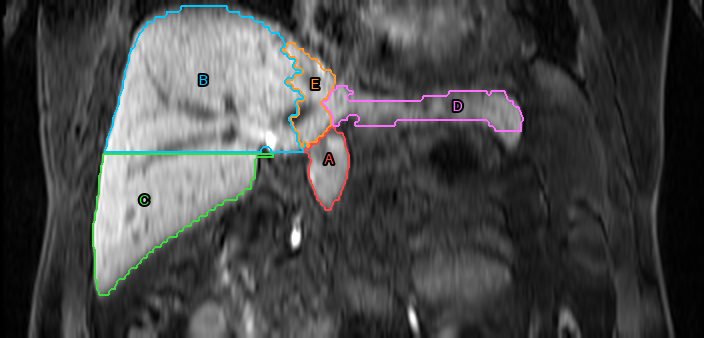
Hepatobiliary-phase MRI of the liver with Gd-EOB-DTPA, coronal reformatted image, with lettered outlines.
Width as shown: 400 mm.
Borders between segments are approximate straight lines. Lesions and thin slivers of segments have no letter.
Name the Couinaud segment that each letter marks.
A: segment I
B: segment VIII
C: segment V
D: segment II
E: segment IV